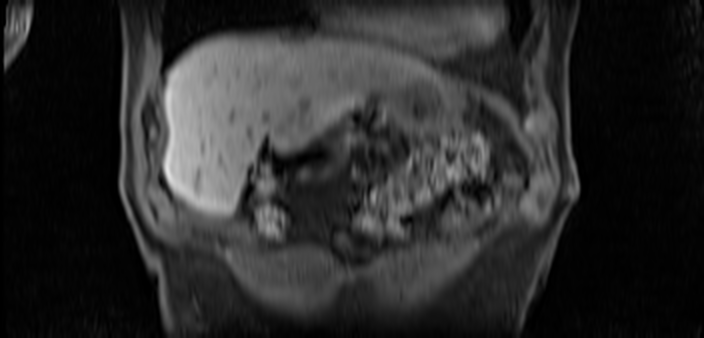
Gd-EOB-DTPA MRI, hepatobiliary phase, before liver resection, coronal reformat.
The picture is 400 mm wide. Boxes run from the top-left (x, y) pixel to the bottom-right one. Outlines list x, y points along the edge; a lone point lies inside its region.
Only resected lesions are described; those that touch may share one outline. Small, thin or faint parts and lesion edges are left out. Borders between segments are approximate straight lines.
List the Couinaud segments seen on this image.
Segments II, III and IV.
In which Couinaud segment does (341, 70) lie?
Segment II (left lateral section, superior).
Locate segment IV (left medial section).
(162, 37) to (317, 221).
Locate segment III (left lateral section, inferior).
(278, 100) to (365, 152).
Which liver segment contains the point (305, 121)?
Segment III (left lateral section, inferior).